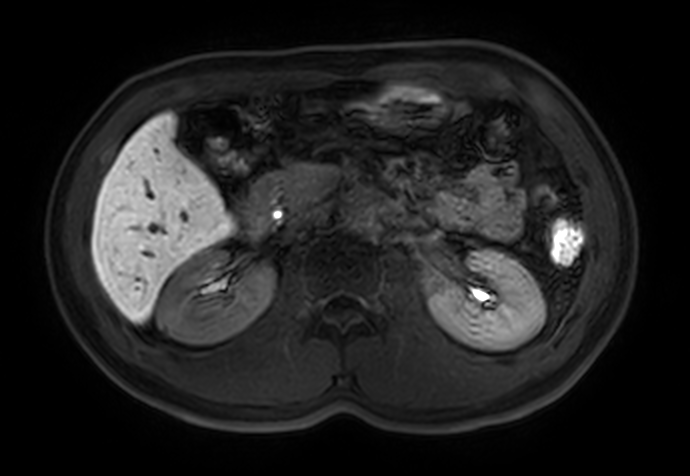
Liver MRI in the hepatobiliary phase after gadoxetic acid, axial slice.
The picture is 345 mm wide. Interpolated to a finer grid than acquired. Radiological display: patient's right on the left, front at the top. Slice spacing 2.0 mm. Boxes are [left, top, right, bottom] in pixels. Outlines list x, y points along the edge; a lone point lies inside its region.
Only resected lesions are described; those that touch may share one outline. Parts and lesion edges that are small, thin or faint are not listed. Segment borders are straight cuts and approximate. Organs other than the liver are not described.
Segment V lies at (152, 189). Segment VI: (132, 267).
No resected lesion lies on this slice.